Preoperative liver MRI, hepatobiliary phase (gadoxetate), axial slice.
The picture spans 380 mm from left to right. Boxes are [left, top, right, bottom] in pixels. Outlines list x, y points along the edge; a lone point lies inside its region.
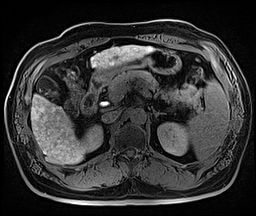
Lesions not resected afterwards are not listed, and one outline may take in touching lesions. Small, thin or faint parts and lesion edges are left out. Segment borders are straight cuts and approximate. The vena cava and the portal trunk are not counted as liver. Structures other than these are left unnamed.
{"liver": "[31, 95, 84, 163] and [91, 45, 154, 67]", "spleen": "[189, 79, 227, 158]", "right paraspinal muscle group (erector spinae)": "[67, 162, 127, 187]", "left paraspinal muscle group (erector spinae)": "[135, 161, 194, 186]", "hepatic lesion": "[114, 55, 118, 59]; in S3; 8 mm across on this slice; hypointense to the surrounding liver"}